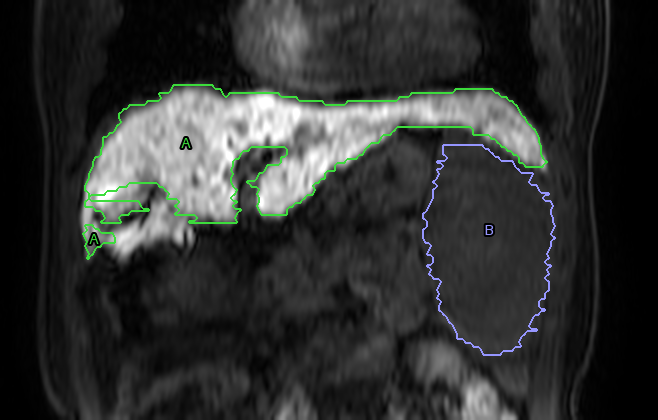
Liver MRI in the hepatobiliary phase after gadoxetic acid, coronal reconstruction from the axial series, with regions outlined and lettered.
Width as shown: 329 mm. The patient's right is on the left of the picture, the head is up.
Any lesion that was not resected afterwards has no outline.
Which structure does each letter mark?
A: liver
B: spleen